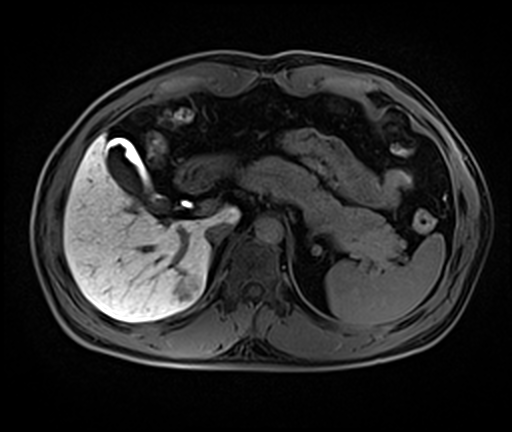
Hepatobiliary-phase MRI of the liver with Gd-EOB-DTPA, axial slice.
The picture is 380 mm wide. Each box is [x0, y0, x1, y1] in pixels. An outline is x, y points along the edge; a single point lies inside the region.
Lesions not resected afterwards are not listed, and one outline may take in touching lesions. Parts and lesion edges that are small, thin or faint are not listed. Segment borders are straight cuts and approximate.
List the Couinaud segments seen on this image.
Segments I, V and VI.
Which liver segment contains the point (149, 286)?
Segment VI (right posterior section, inferior).
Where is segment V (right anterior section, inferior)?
Outline 94,142 101,144 105,150 105,169 111,179 138,208 145,210 162,226 171,226 174,222 182,220 205,220 209,227 203,232 203,237 70,269 64,249 64,214 76,172 88,148.
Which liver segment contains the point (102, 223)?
Segment V (right anterior section, inferior).
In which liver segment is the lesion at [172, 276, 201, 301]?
Segment VI.
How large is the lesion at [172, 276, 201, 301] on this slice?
About 25 mm.